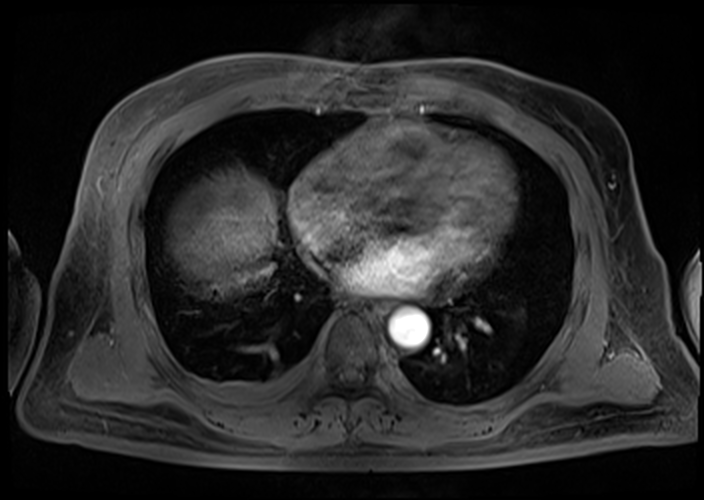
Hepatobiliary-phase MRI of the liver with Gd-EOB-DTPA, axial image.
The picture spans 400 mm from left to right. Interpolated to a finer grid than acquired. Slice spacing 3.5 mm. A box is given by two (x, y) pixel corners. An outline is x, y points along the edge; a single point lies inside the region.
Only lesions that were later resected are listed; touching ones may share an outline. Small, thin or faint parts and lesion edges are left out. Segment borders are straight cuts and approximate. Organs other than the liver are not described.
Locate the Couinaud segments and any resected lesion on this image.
S7: outline (222, 170) (251, 172) (271, 188) (277, 204) (277, 235) (271, 251) (251, 269) (225, 281) (202, 283) (186, 277) (174, 265) (168, 249) (168, 224) (178, 198) (192, 184).
No lesion that was later resected is cut by this slice.